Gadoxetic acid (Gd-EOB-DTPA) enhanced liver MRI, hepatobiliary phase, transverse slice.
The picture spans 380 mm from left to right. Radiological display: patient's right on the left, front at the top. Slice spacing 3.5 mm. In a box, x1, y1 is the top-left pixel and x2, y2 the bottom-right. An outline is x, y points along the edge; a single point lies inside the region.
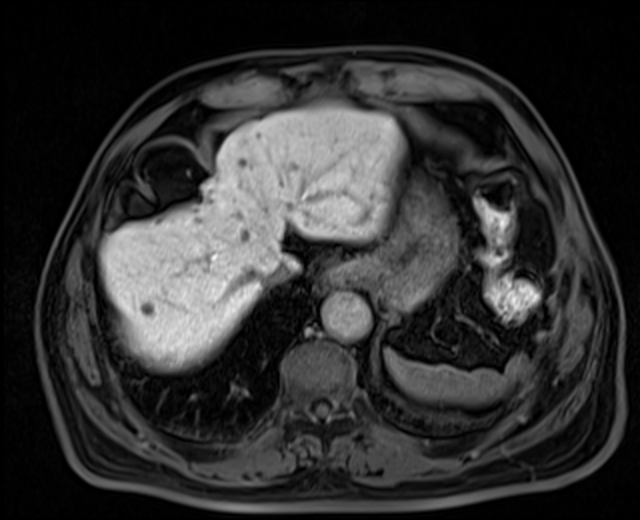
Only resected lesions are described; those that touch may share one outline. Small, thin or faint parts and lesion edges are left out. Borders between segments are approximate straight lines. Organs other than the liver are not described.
S2 lies at (347, 165). S4 lies at (246, 211). S7 lies at (188, 339). S8 is seen at (157, 273).